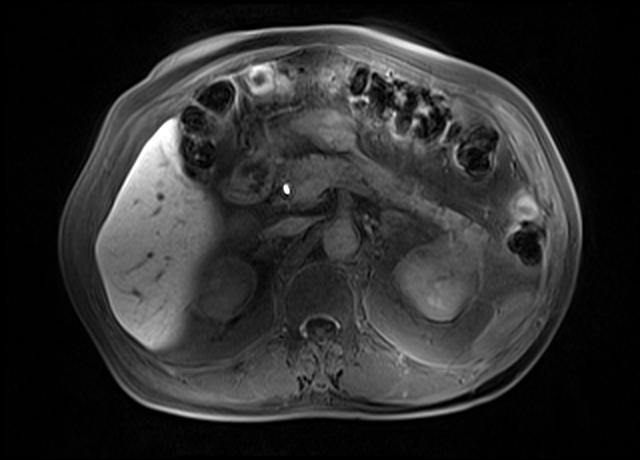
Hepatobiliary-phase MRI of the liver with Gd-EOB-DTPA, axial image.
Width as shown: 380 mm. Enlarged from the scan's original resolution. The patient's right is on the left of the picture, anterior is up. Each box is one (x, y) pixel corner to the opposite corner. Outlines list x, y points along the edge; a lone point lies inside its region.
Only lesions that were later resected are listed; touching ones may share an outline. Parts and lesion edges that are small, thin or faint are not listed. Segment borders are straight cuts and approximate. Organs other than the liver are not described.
Segment 5 lies at outline 166,122 175,124 175,145 181,173 211,206 215,220 213,233 102,233 102,226 140,152. Segment 6: outline 100,232 112,236 211,236 207,249 193,270 189,295 183,306 181,329 171,343 163,347 148,347 114,315 96,259.
This slice passes through no resected lesion.